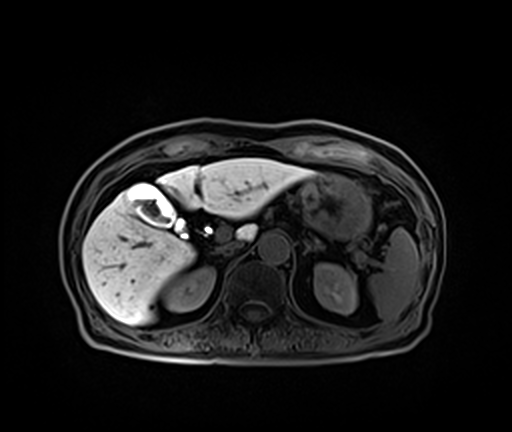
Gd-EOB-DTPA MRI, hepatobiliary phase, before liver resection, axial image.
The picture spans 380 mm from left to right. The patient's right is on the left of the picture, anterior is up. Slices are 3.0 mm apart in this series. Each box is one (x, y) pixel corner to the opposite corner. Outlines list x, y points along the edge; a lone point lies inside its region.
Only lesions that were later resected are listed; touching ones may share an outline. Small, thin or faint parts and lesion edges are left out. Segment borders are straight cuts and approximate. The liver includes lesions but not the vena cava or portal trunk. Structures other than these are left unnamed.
The liver is seen at (82, 196) to (193, 323) and (160, 158) to (311, 217) and (236, 224) to (257, 241). Spleen: (370, 228) to (417, 317).
This slice passes through no resected lesion.